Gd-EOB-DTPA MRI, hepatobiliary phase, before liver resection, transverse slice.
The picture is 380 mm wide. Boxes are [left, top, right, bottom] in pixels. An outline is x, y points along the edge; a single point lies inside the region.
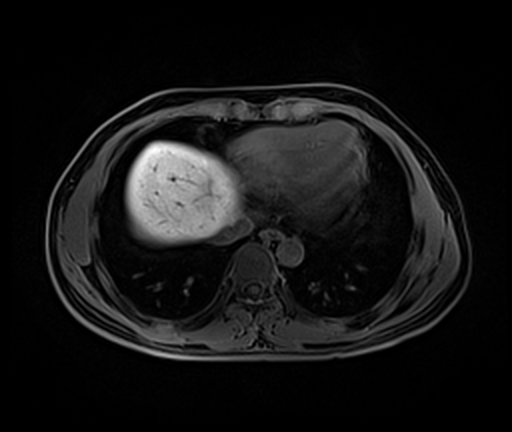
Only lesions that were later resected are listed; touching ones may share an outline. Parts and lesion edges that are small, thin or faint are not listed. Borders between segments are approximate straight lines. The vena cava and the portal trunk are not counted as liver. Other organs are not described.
{"liver": "[124, 140, 237, 243]"}
No resected lesion lies on this slice.